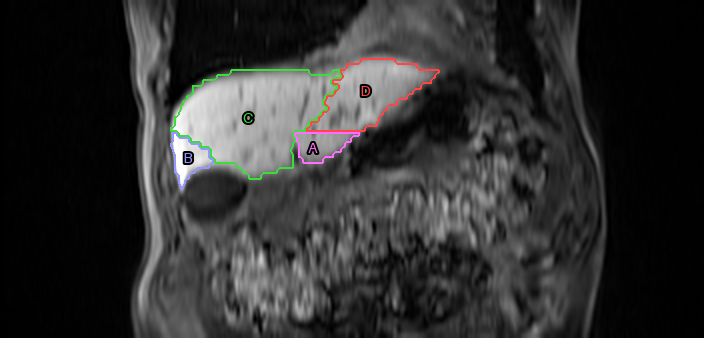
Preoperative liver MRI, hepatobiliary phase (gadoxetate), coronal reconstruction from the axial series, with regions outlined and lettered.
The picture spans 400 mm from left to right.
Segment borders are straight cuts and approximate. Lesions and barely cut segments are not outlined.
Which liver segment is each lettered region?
A: segment 3
B: segment 5
C: segment 4
D: segment 2